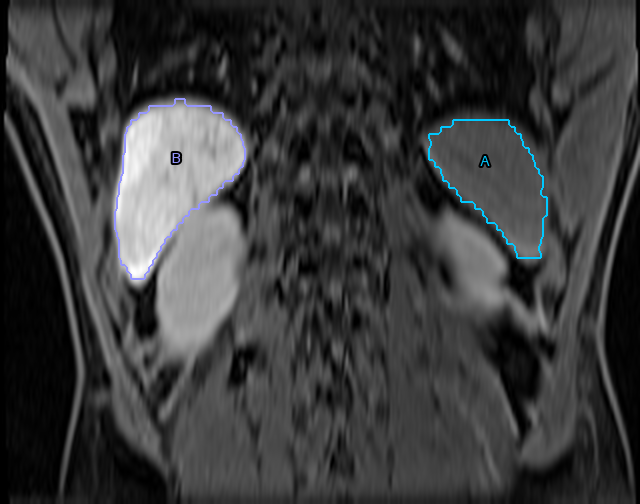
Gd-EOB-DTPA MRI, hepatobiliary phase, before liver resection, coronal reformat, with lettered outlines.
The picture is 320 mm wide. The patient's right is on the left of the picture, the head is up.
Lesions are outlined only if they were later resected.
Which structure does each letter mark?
A: spleen
B: liver